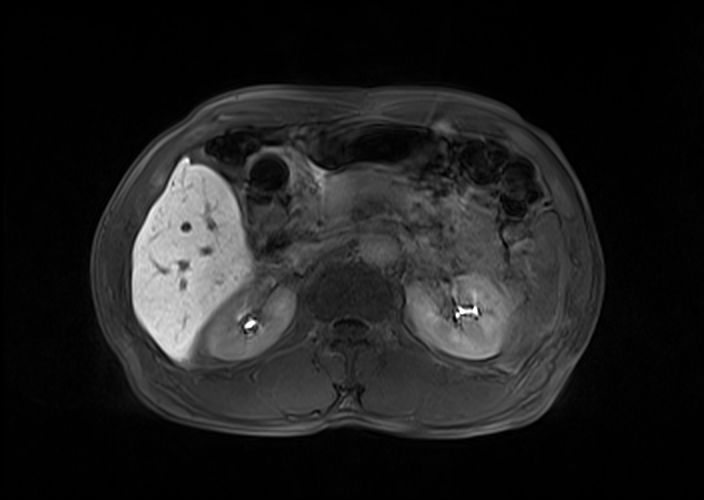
Gd-EOB-DTPA MRI, hepatobiliary phase, before liver resection, axial slice.
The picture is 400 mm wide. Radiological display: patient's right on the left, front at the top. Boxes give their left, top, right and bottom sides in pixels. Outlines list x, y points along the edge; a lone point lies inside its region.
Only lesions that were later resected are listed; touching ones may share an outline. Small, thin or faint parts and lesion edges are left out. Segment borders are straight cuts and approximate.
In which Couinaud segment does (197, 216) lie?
Segment 5.
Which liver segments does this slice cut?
Segments 5 and 6.